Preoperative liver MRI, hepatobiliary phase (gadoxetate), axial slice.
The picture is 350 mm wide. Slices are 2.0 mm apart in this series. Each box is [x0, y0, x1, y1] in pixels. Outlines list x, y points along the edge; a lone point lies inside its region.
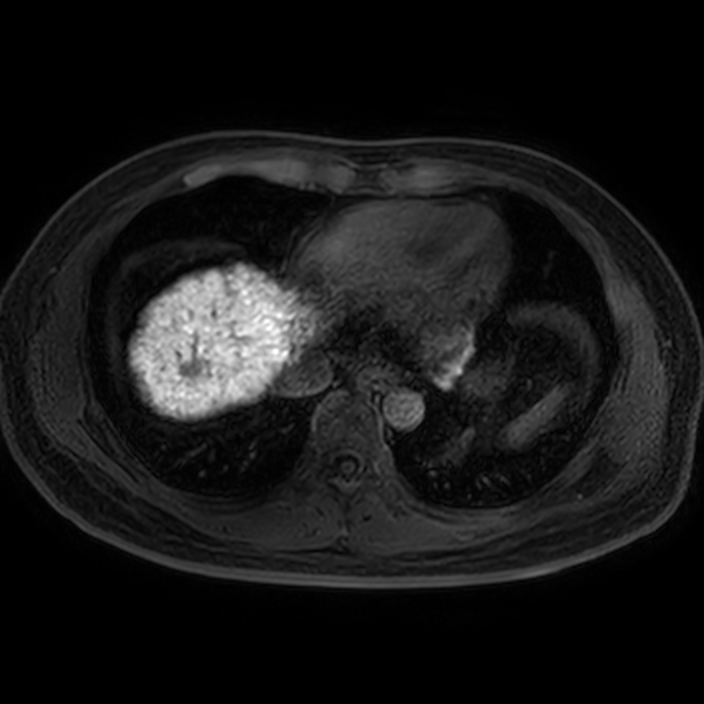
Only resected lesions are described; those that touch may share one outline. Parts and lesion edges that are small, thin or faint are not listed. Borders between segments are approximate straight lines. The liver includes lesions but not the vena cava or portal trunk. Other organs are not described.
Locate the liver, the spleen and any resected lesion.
Liver: [132, 272, 295, 415]. Spleen: outline 554,392 559,392 559,401 555,402 553,413 547,416 547,421 536,427 529,437 512,439 508,428 520,416 535,410 544,398 553,396.